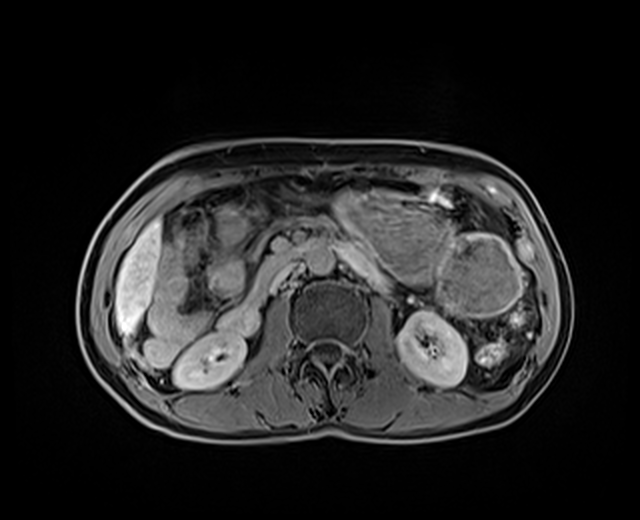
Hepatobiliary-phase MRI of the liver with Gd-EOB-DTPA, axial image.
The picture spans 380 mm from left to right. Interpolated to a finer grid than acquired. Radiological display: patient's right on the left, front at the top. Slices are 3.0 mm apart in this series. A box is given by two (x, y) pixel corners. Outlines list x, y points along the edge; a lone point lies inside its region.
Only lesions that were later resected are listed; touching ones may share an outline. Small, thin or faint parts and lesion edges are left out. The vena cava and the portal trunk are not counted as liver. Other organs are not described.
{"liver": "(114, 216)-(161, 337)", "right paraspinal musculature": "(174, 374)-(321, 427)", "left paraspinal musculature": "(334, 378)-(475, 431)"}
This slice passes through no resected lesion.